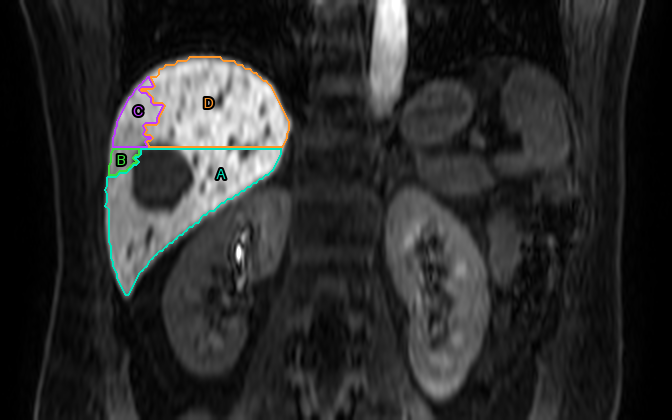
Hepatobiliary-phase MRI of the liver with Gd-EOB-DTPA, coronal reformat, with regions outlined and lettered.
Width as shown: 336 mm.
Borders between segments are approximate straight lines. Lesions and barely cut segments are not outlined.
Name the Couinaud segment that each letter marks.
A: segment VI (right posterior section, inferior)
B: segment V (right anterior section, inferior)
C: segment VIII (right anterior section, superior)
D: segment VII (right posterior section, superior)